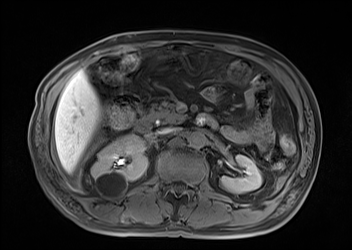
Liver MRI in the hepatobiliary phase after gadoxetic acid, axial image.
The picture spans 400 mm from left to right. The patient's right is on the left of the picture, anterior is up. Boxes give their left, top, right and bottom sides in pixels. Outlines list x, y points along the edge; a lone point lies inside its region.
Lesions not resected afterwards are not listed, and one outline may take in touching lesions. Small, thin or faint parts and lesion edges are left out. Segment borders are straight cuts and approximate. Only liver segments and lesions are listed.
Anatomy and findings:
- Segment V (right anterior section, inferior): (78, 110)
- Segment VI (right posterior section, inferior): (69, 151)
This slice passes through no resected lesion.